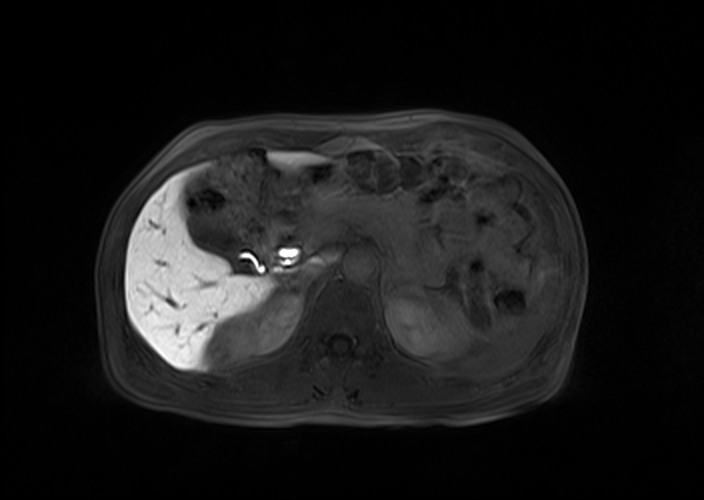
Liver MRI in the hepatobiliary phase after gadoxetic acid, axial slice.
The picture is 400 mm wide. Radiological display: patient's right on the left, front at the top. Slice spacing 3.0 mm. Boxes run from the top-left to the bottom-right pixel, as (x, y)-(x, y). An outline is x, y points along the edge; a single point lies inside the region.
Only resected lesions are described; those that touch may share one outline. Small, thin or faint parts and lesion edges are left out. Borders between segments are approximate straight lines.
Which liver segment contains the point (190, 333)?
Segment 6.
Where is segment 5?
Outline (166, 184) (177, 192) (177, 213) (185, 222) (191, 239) (202, 250) (225, 260) (234, 274) (271, 278) (273, 289) (128, 303) (126, 256) (130, 236) (148, 200).
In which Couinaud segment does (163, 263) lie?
Segment 5.
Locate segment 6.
Outline (236, 292) (267, 292) (267, 299) (241, 314) (257, 328) (251, 353) (245, 359) (223, 367) (206, 363) (205, 369) (178, 369) (170, 365) (138, 331) (128, 311) (128, 304).
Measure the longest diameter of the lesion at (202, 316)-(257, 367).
About 36 mm.
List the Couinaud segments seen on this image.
Segments 3, 5 and 6.